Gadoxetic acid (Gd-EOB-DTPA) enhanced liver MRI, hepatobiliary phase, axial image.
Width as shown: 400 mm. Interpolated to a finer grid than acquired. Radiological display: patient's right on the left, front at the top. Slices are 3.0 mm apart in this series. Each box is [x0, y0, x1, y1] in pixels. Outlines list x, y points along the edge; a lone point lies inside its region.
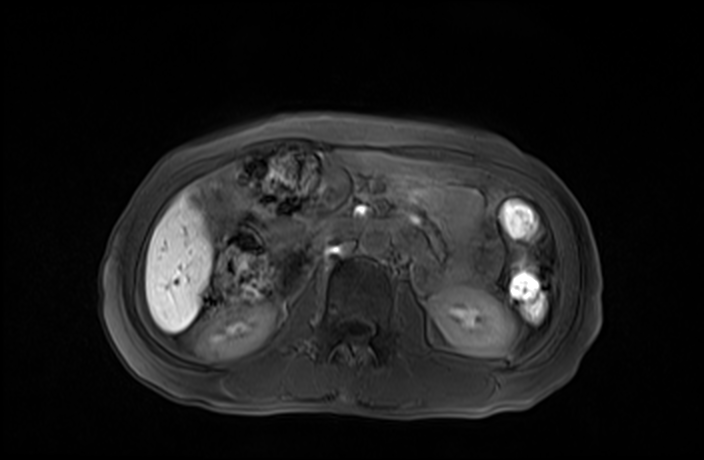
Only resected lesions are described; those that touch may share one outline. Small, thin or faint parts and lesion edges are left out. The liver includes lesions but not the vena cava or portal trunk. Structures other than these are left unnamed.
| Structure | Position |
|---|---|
| liver | [146, 198, 209, 333] |
| right paraspinal musculature | (301, 374) |
| left paraspinal musculature | (412, 377) |
No lesion that was later resected is cut by this slice.